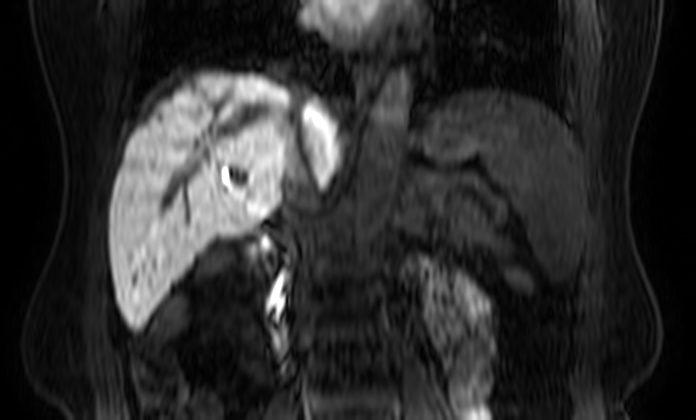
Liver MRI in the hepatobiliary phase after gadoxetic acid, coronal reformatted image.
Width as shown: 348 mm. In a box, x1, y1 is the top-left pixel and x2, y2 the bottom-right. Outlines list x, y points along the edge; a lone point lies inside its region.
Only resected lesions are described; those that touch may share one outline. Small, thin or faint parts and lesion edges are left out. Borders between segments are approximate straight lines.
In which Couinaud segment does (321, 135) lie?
Segment I.
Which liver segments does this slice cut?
Segments I, V, VI, VII and VIII.